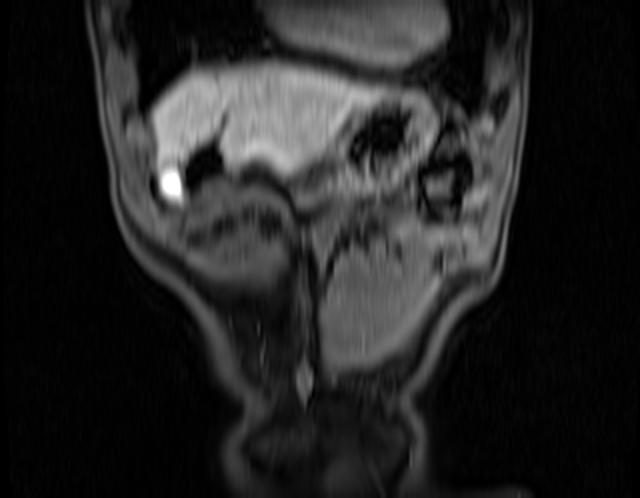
Gadoxetic acid (Gd-EOB-DTPA) enhanced liver MRI, hepatobiliary phase, coronal reformat.
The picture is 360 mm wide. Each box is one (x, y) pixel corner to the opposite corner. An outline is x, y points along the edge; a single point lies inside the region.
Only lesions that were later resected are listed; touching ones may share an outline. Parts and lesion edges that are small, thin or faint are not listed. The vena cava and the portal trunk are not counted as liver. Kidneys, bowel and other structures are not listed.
The liver occupies outline 279,62 362,75 363,85 381,94 381,104 361,105 345,117 347,129 337,147 322,161 309,161 296,180 279,180 260,161 241,167 240,180 231,180 219,131 197,142 184,161 158,166 150,113 163,93 172,93 177,81 191,75 232,75 235,68 276,68.